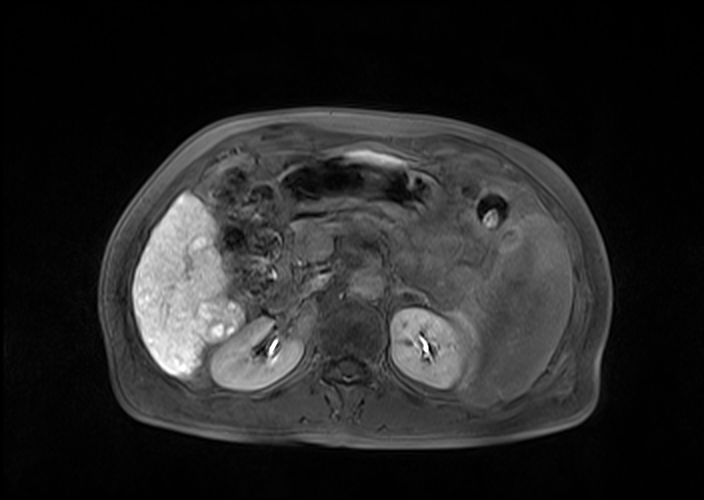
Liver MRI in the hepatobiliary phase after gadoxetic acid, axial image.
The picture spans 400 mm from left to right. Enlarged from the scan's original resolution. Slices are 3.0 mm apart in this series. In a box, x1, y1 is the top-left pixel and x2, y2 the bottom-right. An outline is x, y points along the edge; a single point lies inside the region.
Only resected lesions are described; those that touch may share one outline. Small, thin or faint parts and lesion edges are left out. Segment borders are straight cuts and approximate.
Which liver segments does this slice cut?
Segments III, V and VI.
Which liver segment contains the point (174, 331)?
Segment VI (right posterior section, inferior).
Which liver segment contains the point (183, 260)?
Segment V (right anterior section, inferior).